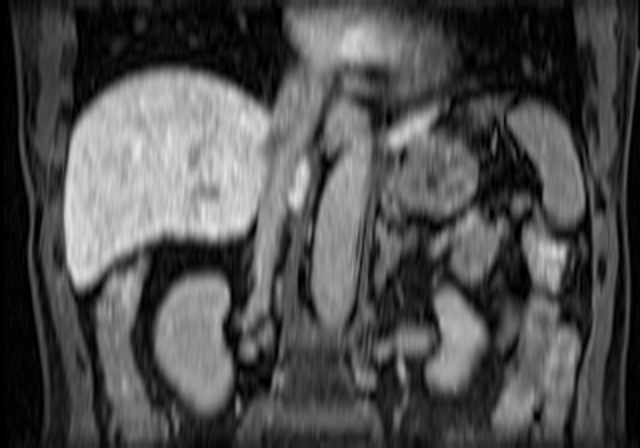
Liver MRI in the hepatobiliary phase after gadoxetic acid, coronal reconstruction from the axial series.
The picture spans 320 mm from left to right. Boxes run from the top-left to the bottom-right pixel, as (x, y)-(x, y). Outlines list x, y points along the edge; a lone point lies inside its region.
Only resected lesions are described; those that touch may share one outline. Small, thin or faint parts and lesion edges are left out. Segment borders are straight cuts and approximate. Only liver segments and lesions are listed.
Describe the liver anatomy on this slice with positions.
Segment I (caudate lobe) is seen at (298, 195). Segment II (left lateral section, superior) is seen at outline (405, 119) (430, 119) (431, 131) (426, 139) (411, 139) (408, 146) (391, 146) (392, 127) (402, 126). Segment V (right anterior section, inferior) occupies outline (66, 189) (261, 189) (261, 201) (244, 230) (229, 230) (226, 237) (149, 237) (134, 251) (121, 251) (114, 265) (97, 274) (94, 286) (75, 286) (62, 236). Segment VIII (right anterior section, superior) is seen at outline (149, 63) (190, 63) (193, 70) (216, 70) (219, 77) (232, 77) (243, 96) (261, 106) (271, 127) (266, 188) (64, 187) (70, 141) (84, 106) (115, 77) (146, 70).